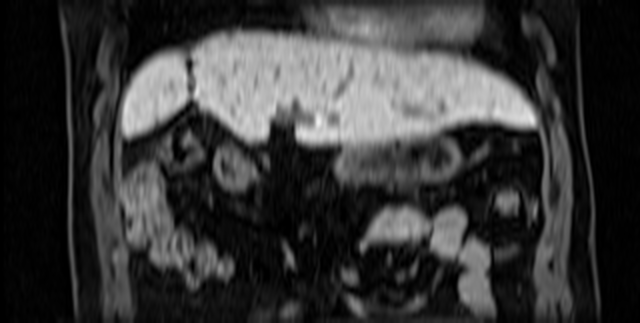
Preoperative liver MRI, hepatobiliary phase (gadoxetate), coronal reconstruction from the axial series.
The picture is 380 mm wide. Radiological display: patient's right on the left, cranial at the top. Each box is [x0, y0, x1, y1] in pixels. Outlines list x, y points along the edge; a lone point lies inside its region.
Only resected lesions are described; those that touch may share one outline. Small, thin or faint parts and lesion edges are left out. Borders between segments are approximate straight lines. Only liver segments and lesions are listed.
Segment 2: (361, 80). Segment 3 is seen at (315, 130). Segment 4 lies at (245, 77). Segment 8: (164, 85).
This slice passes through no resected lesion.